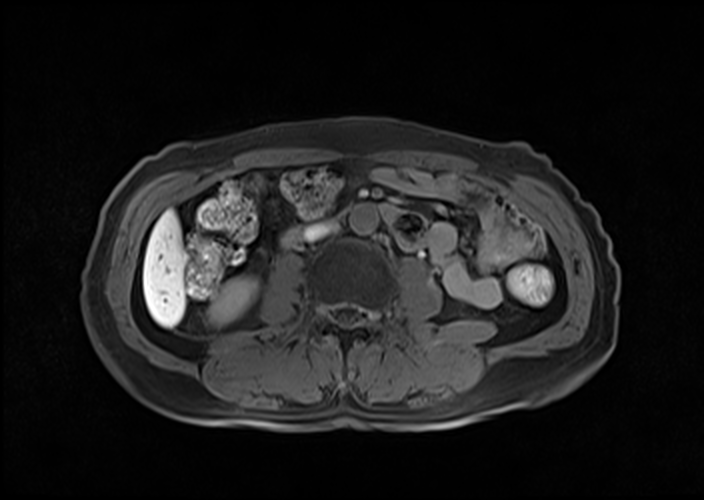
Hepatobiliary-phase MRI of the liver with Gd-EOB-DTPA, transverse slice.
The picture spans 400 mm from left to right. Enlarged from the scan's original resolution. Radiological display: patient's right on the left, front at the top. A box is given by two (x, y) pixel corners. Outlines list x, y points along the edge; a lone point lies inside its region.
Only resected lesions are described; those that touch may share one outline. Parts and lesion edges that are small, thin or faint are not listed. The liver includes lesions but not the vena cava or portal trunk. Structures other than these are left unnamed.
The liver is seen at (144, 208)-(185, 327). The right paraspinal muscle group (erector spinae) occupies (206, 340)-(337, 405). Left paraspinal muscle group (erector spinae): (350, 346)-(477, 401).